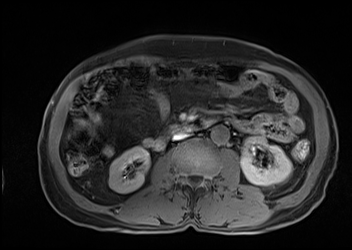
Preoperative liver MRI, hepatobiliary phase (gadoxetate), axial image.
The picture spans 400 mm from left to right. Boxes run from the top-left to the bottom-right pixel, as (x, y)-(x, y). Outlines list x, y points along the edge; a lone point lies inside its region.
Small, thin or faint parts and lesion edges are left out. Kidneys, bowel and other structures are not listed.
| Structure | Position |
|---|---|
| right back muscle group (paraspinal) | outline (153, 191) (172, 191) (174, 193) (179, 192) (182, 194) (185, 199) (185, 206) (178, 222) (171, 224) (158, 219) (158, 224) (156, 225) (127, 221) (119, 217) (118, 210) (120, 208) (135, 199) (149, 195) |
| left back muscle group (paraspinal) | outline (217, 188) (224, 188) (238, 198) (262, 202) (266, 207) (265, 214) (260, 220) (242, 226) (227, 227) (226, 222) (222, 222) (220, 224) (205, 224) (200, 222) (198, 214) (195, 210) (196, 201) (201, 195) (206, 193) (211, 194) |